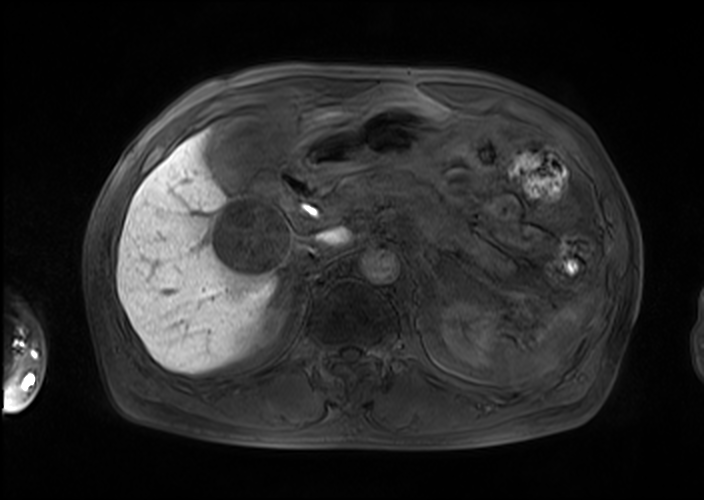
Gadoxetic acid (Gd-EOB-DTPA) enhanced liver MRI, hepatobiliary phase, axial slice.
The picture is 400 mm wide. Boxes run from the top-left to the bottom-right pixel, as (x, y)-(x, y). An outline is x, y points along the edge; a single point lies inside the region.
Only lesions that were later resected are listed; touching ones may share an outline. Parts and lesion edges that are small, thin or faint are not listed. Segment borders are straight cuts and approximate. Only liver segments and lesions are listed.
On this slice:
- Couinaud segment I: outline (334, 228) (343, 228) (347, 232) (347, 239) (345, 241) (340, 241) (339, 243) (330, 243) (329, 241) (322, 241) (321, 239) (318, 239) (318, 234) (323, 234) (324, 232) (333, 230)
- Couinaud segment V: outline (192, 138) (199, 138) (203, 165) (224, 198) (244, 194) (263, 198) (287, 218) (291, 247) (279, 269) (118, 275) (120, 238) (134, 194) (178, 146)
- Couinaud segment VI: outline (258, 270) (277, 271) (253, 341) (229, 361) (193, 373) (170, 369) (154, 359) (134, 329) (118, 293) (120, 274)
- Liver lesion: outline (236, 200) (255, 200) (269, 206) (289, 226) (287, 253) (275, 267) (261, 275) (234, 273) (214, 253) (214, 220) (226, 204); lying in Couinaud segment V; longest diameter 46 mm here; darker than the surrounding parenchyma